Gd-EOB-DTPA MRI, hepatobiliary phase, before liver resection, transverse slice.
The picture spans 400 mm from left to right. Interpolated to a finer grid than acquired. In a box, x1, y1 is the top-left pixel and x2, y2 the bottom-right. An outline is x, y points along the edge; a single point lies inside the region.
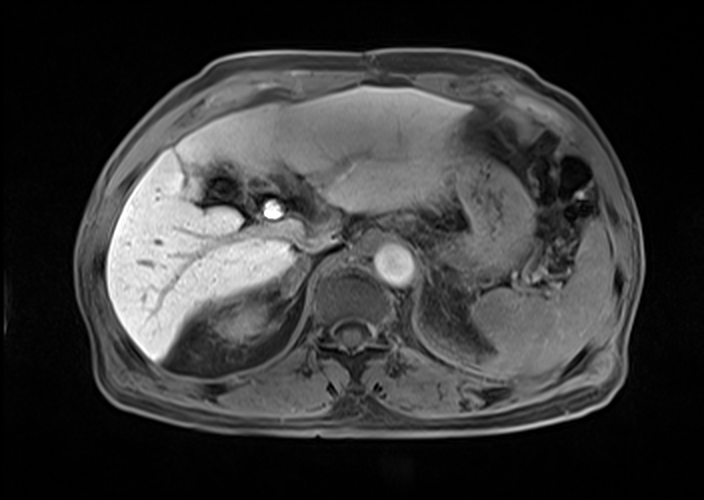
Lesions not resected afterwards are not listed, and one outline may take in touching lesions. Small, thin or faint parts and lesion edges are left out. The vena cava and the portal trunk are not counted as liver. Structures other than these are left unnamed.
Findings:
- Liver: outline 356,86 415,88 471,104 437,195 389,213 352,213 324,201 312,174 299,167 265,173 229,161 200,167 178,153 181,193 194,208 237,210 244,238 287,240 295,261 265,285 202,307 159,363 146,357 114,313 106,287 118,216 146,170 166,148 222,116
- Spleen: outline 592,228 603,230 607,238 607,295 591,327 575,349 551,363 500,359 496,344 474,321 474,306 496,290 507,290 510,296 520,298 555,292 576,271 578,248